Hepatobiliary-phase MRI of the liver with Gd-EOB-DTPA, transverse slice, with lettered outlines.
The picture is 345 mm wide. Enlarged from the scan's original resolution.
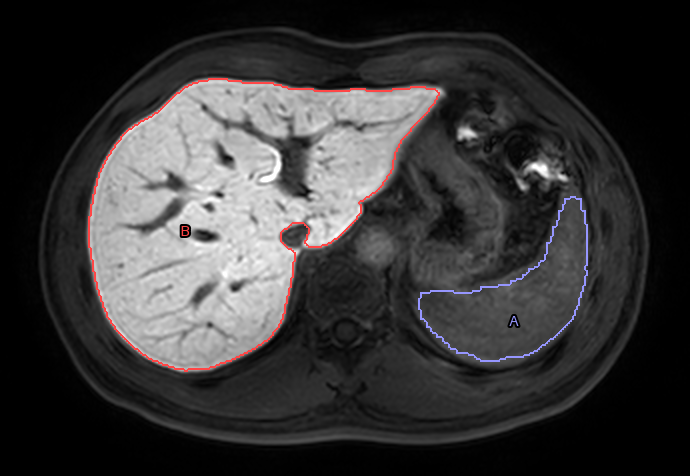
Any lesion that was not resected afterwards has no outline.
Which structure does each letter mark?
A: spleen
B: liver